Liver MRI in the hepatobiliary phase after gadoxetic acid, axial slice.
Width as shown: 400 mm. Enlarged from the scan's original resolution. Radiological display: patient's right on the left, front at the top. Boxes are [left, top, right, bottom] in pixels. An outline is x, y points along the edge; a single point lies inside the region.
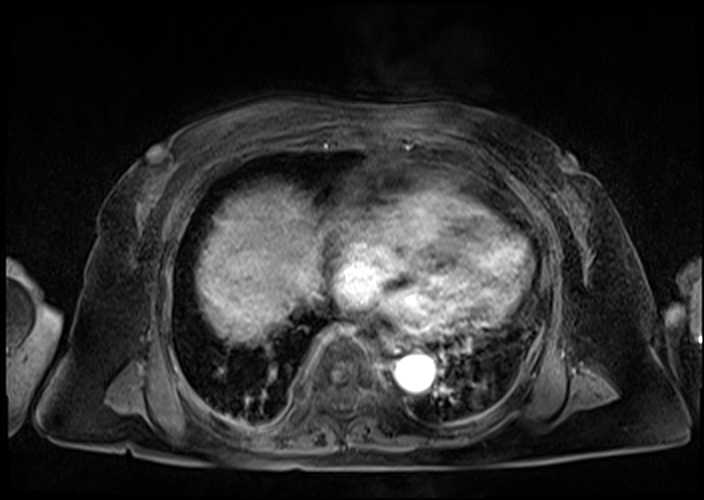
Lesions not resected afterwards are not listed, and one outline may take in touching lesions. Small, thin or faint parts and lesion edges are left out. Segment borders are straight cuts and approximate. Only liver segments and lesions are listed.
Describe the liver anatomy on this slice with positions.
Segment IV is seen at (285, 228). Segment VII: (241, 312). Segment VIII is seen at (243, 262).
This slice passes through no resected lesion.